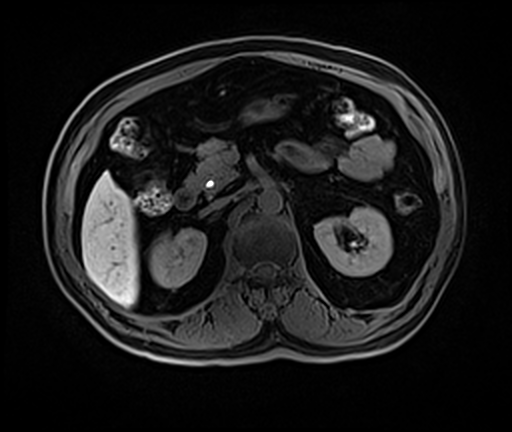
Gadoxetic acid (Gd-EOB-DTPA) enhanced liver MRI, hepatobiliary phase, axial slice.
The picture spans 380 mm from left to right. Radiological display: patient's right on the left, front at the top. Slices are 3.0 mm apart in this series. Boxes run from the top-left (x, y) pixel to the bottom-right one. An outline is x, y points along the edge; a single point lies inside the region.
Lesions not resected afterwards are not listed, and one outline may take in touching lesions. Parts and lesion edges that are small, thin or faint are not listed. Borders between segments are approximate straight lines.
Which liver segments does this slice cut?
Segments V and VI.
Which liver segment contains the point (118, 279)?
Segment VI (right posterior section, inferior).
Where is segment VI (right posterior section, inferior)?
Outline 136,256 137,303 128,309 114,303 96,287 84,264.